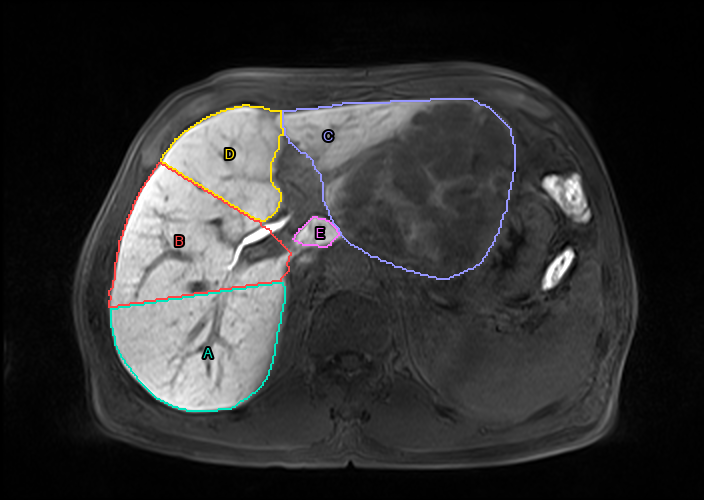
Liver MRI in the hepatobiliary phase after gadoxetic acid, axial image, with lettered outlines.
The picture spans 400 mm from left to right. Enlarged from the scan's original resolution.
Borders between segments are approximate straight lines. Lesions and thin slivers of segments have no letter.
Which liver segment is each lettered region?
A: segment VII (right posterior section, superior)
B: segment VIII (right anterior section, superior)
C: segment III (left lateral section, inferior)
D: segment IV (left medial section)
E: segment I (caudate lobe)